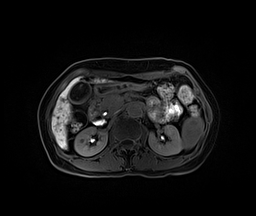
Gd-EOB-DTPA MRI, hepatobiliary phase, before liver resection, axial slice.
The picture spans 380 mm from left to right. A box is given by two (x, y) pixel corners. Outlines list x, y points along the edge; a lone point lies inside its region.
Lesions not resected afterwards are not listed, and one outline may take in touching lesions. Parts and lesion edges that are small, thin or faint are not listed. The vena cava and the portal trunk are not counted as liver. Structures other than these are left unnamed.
Liver: outline (78, 78) (79, 78) (79, 79) (77, 82) (67, 92) (67, 99) (69, 102) (70, 109) (68, 118) (63, 125) (65, 132) (66, 147) (63, 148) (58, 144) (56, 137) (53, 132) (52, 118) (54, 115) (54, 109) (56, 106) (59, 95) (60, 95) (64, 90) (68, 88) (68, 84). The spleen is seen at outline (195, 117) (198, 118) (201, 123) (200, 135) (191, 146) (187, 147) (183, 137) (182, 127) (186, 120). The right paraspinal muscle group (erector spinae) occupies outline (109, 153) (113, 153) (116, 156) (124, 159) (124, 164) (121, 166) (120, 170) (89, 170) (84, 167) (80, 167) (74, 163) (75, 160) (98, 161) (100, 158). Left paraspinal muscle group (erector spinae): outline (145, 152) (154, 156) (160, 162) (172, 159) (181, 159) (181, 160) (176, 164) (164, 168) (153, 169) (150, 167) (137, 169) (133, 164) (133, 157) (138, 155) (138, 158) (141, 159) (142, 154).
No resected lesion lies on this slice.